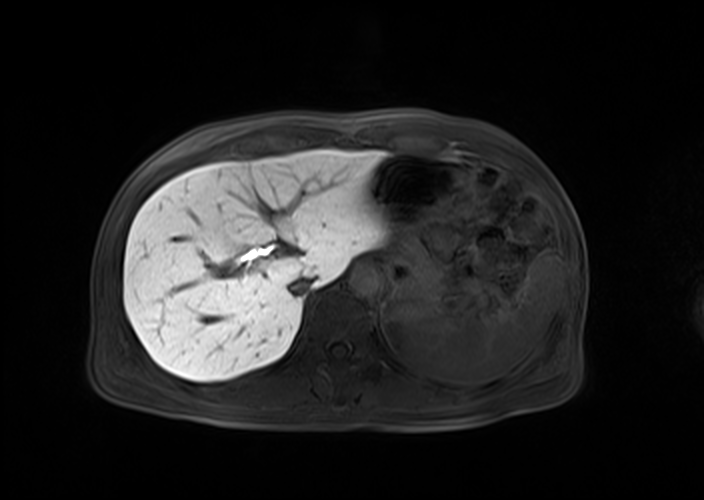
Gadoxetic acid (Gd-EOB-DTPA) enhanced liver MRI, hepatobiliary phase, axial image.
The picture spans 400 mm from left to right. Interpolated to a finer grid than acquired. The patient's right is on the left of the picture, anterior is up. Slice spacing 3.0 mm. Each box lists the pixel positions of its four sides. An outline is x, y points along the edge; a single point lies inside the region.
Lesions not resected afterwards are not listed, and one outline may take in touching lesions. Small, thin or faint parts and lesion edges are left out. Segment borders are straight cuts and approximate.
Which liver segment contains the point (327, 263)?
Couinaud segment I.
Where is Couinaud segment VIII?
Outline (154, 190) (156, 196) (258, 254) (279, 262) (289, 282) (287, 291) (295, 295) (134, 329) (124, 305) (124, 248) (138, 208).
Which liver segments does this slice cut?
Couinaud segments I, III, IV, VII and VIII.
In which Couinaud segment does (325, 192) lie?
Couinaud segment III.